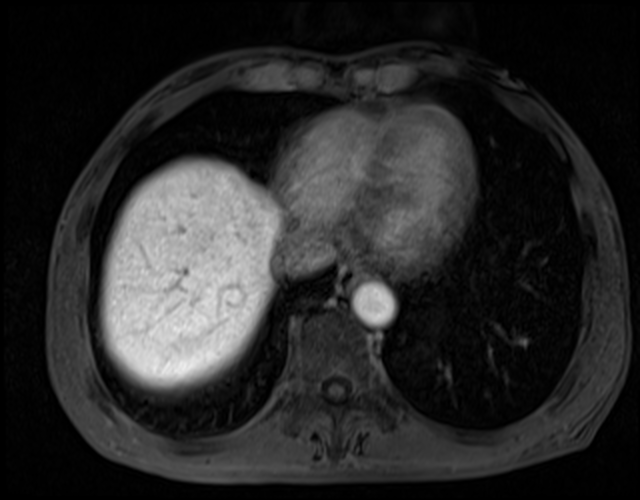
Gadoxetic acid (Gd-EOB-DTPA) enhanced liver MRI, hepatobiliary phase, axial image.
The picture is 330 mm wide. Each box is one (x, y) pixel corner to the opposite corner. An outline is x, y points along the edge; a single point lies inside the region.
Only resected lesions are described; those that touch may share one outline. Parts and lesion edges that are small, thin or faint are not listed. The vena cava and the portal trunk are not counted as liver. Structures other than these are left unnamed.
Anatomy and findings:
- Liver: outline 182,158 229,162 277,202 281,233 267,262 273,287 247,347 233,365 217,377 191,387 146,389 118,367 106,347 100,321 102,264 114,220 130,192 150,174